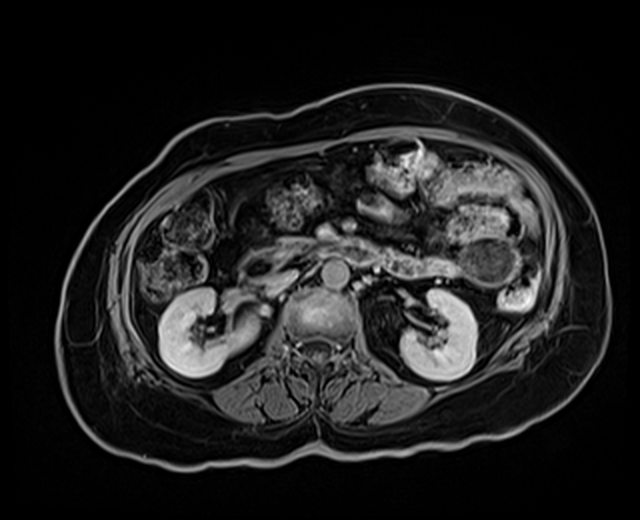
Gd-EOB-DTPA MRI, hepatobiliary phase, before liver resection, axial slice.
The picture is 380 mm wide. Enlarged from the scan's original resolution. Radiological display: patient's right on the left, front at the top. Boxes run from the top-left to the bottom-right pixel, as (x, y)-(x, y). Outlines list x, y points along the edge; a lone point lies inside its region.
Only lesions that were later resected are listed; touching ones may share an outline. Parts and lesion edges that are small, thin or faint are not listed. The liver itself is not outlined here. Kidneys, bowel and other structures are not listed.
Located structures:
- Right paraspinal musculature: (212, 376)-(309, 423)
- Left paraspinal musculature: (324, 376)-(429, 425)